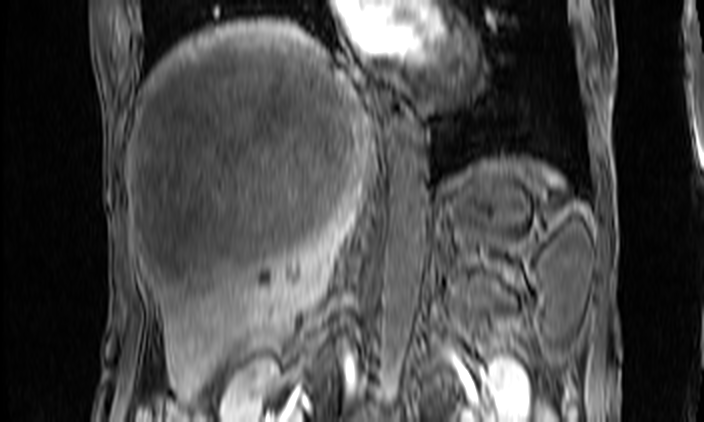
Preoperative liver MRI, hepatobiliary phase (gadoxetate), coronal reconstruction from the axial series.
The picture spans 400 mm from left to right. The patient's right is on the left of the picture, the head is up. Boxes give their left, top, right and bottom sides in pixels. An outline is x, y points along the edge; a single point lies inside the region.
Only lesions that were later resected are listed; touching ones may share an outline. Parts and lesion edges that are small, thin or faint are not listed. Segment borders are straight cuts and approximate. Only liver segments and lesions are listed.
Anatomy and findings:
- Segment 2: (491, 165)
- Segment 5: left=146, top=274, right=325, bottom=405
- Segment 7: outline (351, 158) (363, 159) (365, 193) (331, 273) (324, 273) (326, 263) (290, 241) (296, 217) (278, 204) (278, 196) (292, 195) (309, 179)
- Segment 8: left=124, top=16, right=369, bottom=274
- Liver lesion: left=130, top=26, right=359, bottom=305; in segment 8; measuring 173 mm on this slice; darker than the surrounding parenchyma